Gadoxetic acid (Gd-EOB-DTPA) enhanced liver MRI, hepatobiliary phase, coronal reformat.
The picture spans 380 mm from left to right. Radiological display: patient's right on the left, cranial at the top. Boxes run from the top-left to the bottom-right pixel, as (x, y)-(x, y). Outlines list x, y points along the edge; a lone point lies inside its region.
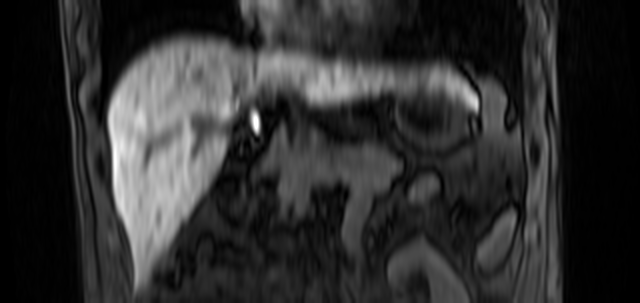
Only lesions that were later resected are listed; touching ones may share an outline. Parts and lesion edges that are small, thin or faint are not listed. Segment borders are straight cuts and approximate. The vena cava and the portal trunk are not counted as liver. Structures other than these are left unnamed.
{"liver": "outline (179, 30) (208, 30) (228, 40) (235, 51) (291, 51) (321, 61) (355, 61) (375, 71) (451, 66) (471, 89) (371, 90) (356, 100) (313, 105) (300, 90) (285, 85) (239, 95) (222, 120) (191, 115) (197, 131) (227, 137) (225, 155) (171, 241) (137, 277) (128, 228) (114, 195) (110, 102) (136, 56)", "spleen": "outline (505, 212) (511, 213) (515, 225) (513, 241) (509, 243) (501, 266) (492, 267) (490, 272) (487, 272) (485, 267) (475, 267) (474, 263) (480, 261) (478, 248) (482, 238) (490, 236) (492, 228) (504, 220)"}